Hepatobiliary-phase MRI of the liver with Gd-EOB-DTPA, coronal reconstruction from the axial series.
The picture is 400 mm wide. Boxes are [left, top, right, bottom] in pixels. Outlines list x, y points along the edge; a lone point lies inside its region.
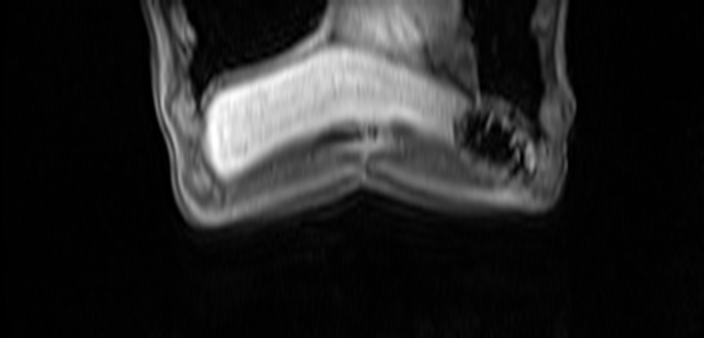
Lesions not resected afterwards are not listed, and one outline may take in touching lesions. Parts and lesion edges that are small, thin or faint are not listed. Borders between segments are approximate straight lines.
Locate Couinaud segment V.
Outline 205,137 218,137 219,141 223,143 225,157 221,167 225,170 225,172 222,174 215,173 214,170 216,165 208,162 206,157 208,149 204,141.
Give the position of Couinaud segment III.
Outline 327,100 464,100 465,104 457,107 457,120 453,122 453,141 457,146 443,147 434,136 419,136 416,126 327,126 312,136 312,117.
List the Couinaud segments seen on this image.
Couinaud segments II, III, IV and V.
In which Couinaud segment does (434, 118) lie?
Couinaud segment III.